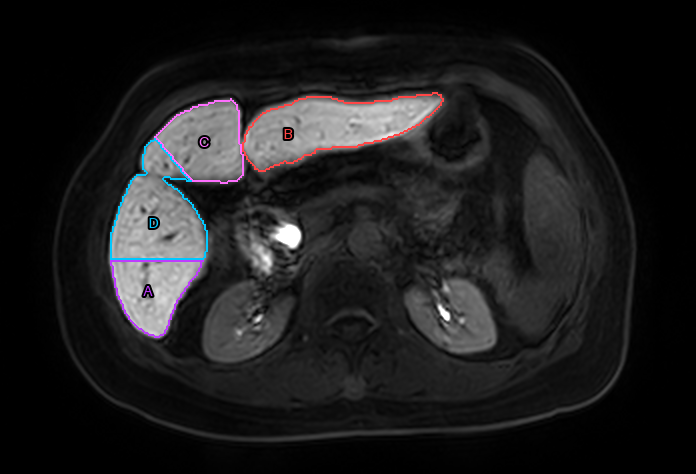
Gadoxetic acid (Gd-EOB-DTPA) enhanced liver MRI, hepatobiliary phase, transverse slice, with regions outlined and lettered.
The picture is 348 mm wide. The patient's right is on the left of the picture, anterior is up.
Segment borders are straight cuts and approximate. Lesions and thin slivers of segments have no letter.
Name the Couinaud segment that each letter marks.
A: segment VI (right posterior section, inferior)
B: segment III (left lateral section, inferior)
C: segment IV (left medial section)
D: segment V (right anterior section, inferior)